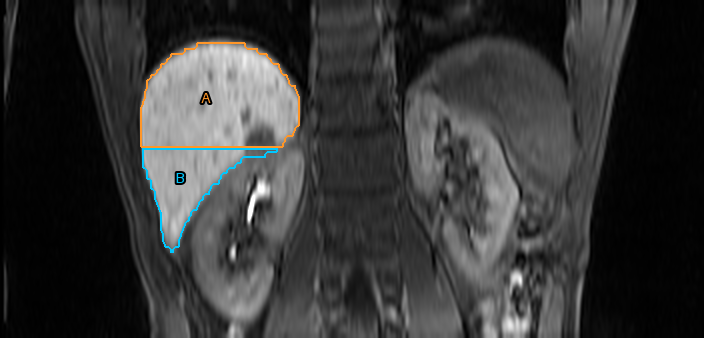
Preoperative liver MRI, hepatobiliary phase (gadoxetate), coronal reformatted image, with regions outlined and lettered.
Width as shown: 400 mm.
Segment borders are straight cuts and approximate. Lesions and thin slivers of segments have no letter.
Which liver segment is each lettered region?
A: segment VII
B: segment VI